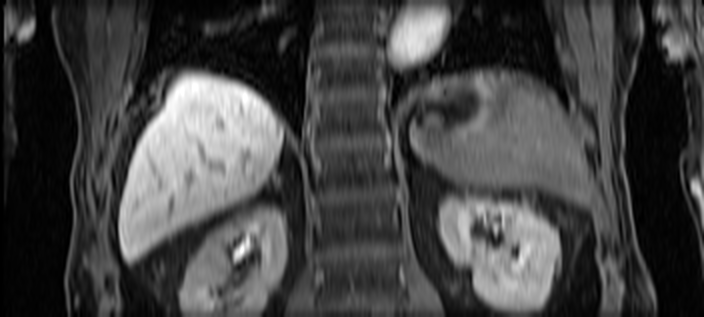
Preoperative liver MRI, hepatobiliary phase (gadoxetate), coronal reformat.
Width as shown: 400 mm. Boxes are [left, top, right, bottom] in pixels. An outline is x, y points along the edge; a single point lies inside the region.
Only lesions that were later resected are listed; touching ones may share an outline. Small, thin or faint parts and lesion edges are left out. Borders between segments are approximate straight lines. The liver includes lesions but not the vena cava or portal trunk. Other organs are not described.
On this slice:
- Liver: outline 185,74 212,74 215,79 232,79 235,85 245,85 253,95 258,95 281,128 279,151 267,178 255,194 247,194 244,200 235,200 220,210 211,210 200,221 179,226 177,231 171,231 168,237 147,247 129,263 122,252 118,223 130,165 146,128 164,109 170,91
- Spleen: outline 498,85 529,85 547,101 577,149 586,200 544,184 465,184 422,157 416,144 427,137 478,137 474,128 496,109 486,101
This slice passes through no resected lesion.